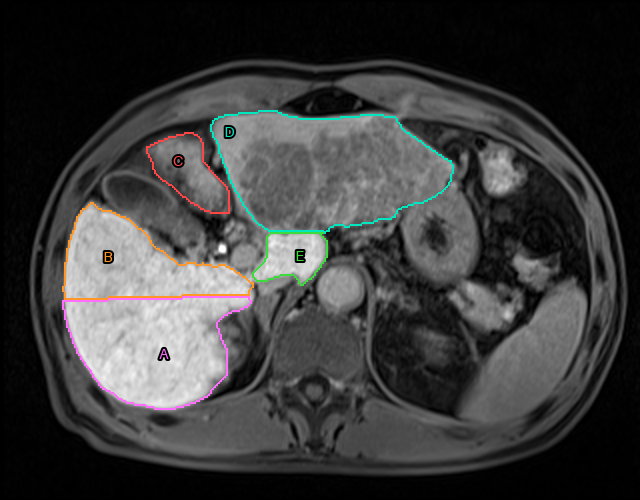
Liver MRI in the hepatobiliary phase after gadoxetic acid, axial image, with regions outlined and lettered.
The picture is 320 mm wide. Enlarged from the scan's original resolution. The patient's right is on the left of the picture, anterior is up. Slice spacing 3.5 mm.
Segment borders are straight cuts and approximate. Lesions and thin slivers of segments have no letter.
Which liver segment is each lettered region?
A: segment VI
B: segment V
C: segment IV
D: segment III
E: segment I